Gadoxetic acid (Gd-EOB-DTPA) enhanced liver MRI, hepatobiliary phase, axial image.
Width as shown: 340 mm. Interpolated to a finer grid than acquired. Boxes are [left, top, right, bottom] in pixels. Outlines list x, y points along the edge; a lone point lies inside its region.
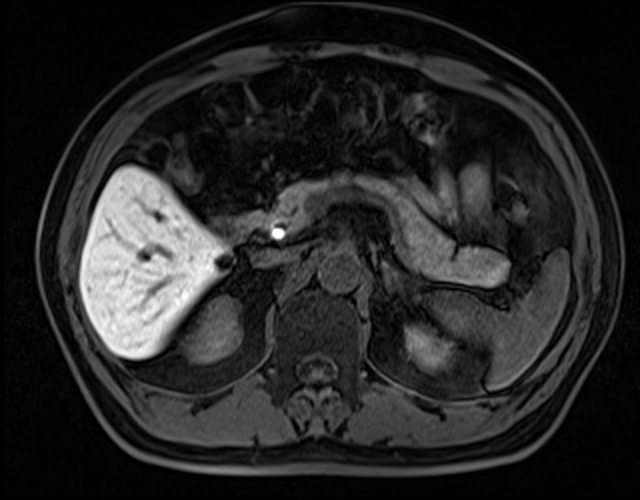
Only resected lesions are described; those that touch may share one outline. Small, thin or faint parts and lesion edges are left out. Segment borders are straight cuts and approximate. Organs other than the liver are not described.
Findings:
- Couinaud segment V: [82, 166, 235, 263]
- Couinaud segment VI: [80, 264, 235, 359]
No resected lesion lies on this slice.